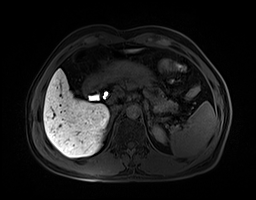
Preoperative liver MRI, hepatobiliary phase (gadoxetate), axial slice.
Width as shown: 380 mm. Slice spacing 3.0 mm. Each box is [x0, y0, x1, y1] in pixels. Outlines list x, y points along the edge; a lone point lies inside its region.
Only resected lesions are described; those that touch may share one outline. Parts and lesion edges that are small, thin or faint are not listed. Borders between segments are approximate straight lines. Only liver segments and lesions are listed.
Segment V lies at (65, 105). Segment VI is seen at (74, 137).
No resected lesion lies on this slice.